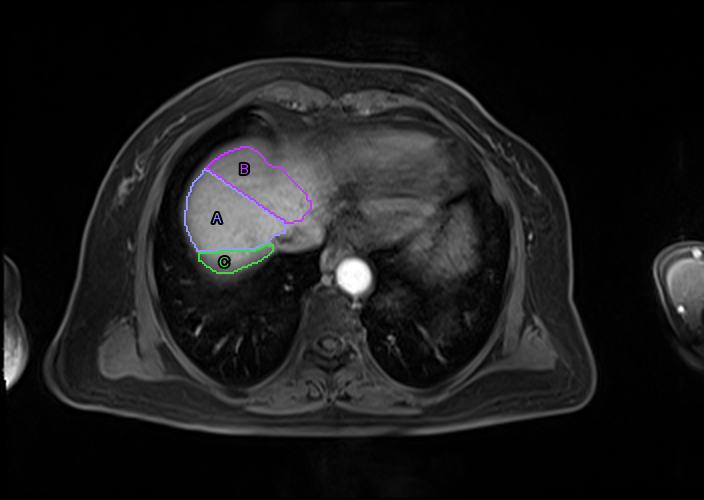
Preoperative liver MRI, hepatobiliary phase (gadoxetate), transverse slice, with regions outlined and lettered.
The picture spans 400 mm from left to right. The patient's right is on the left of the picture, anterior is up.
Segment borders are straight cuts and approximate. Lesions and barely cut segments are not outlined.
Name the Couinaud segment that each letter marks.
A: segment VIII (right anterior section, superior)
B: segment IV (left medial section)
C: segment VII (right posterior section, superior)